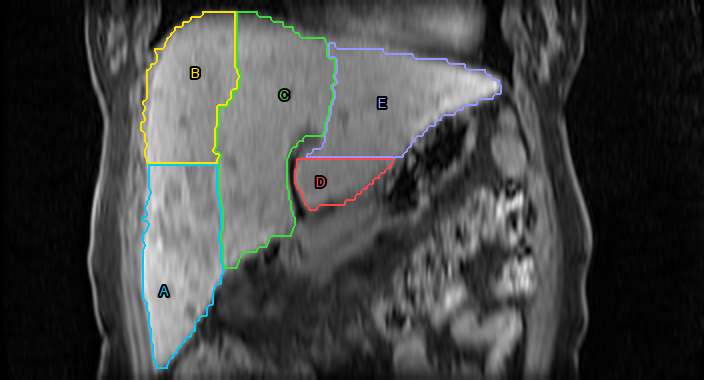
Liver MRI in the hepatobiliary phase after gadoxetic acid, coronal reformat, with lettered outlines.
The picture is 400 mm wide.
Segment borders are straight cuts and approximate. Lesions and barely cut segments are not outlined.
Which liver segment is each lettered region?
A: Couinaud segment V
B: Couinaud segment VIII
C: Couinaud segment IV
D: Couinaud segment III
E: Couinaud segment II